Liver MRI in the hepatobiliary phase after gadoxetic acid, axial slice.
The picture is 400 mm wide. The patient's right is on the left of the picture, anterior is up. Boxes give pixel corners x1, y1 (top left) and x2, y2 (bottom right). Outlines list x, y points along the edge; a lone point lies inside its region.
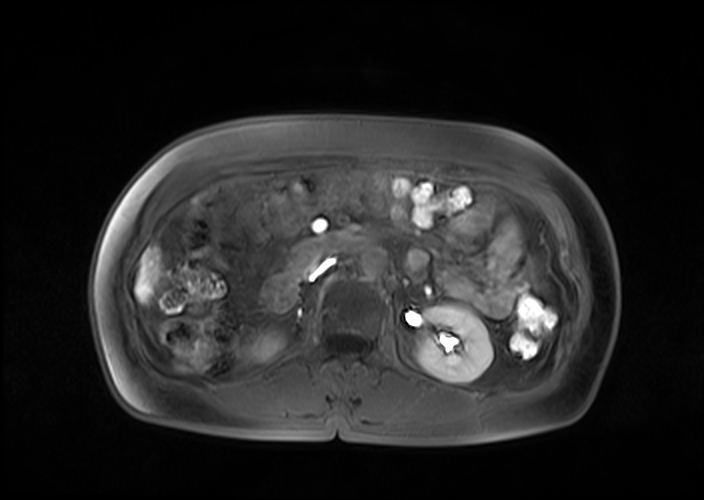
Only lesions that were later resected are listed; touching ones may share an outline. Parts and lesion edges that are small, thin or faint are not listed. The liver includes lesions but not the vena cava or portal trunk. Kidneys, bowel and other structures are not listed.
Liver: (148, 276). The right paraspinal muscle group lies at (296, 390). Left paraspinal muscle group: (388, 398).